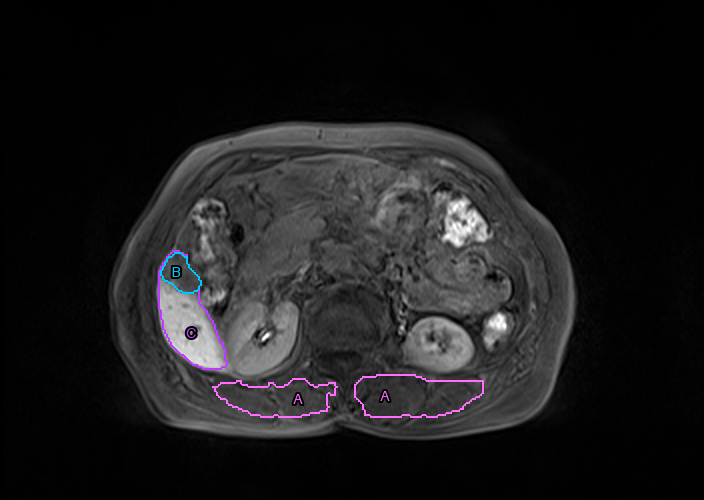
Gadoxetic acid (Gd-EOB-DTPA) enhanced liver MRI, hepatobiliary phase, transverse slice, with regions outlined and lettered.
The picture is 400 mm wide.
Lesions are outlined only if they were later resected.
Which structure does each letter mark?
A: paraspinal muscle group
B: liver lesion (later resected)
C: liver